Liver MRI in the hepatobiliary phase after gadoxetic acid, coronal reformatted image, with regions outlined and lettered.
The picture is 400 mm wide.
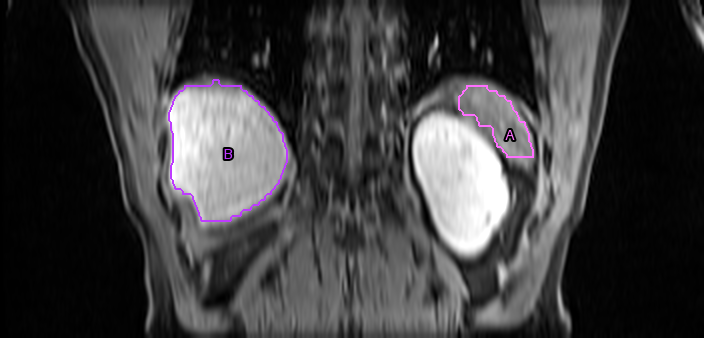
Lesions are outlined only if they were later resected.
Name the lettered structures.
A: spleen
B: liver